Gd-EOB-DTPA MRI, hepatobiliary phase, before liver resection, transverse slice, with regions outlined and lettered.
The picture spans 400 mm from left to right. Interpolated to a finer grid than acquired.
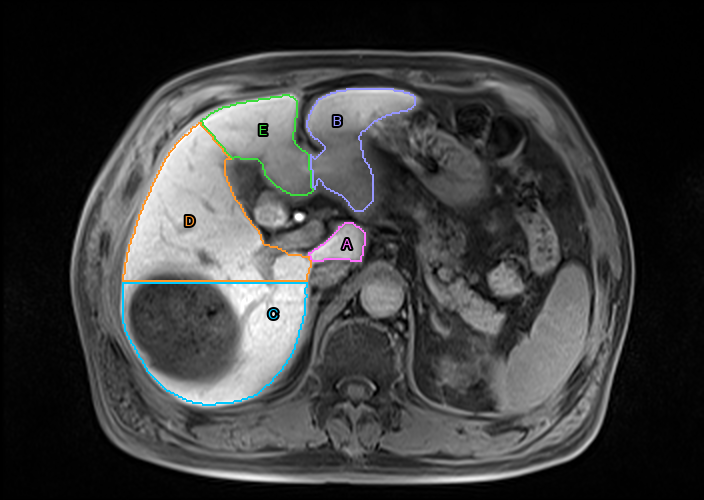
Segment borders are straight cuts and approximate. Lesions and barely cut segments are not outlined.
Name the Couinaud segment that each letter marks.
A: segment I
B: segment III
C: segment VI
D: segment V
E: segment IV